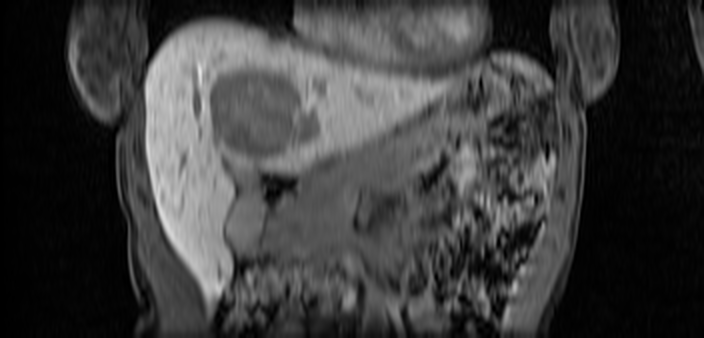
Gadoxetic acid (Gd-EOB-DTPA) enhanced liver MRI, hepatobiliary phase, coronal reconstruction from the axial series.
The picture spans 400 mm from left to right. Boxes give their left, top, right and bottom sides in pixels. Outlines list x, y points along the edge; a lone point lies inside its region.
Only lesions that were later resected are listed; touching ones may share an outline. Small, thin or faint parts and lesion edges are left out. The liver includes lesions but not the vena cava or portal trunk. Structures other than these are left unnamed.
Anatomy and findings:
- Liver: outline (193, 21) (250, 26) (271, 48) (313, 48) (315, 63) (366, 63) (369, 74) (426, 74) (429, 85) (447, 85) (444, 94) (399, 120) (390, 136) (317, 157) (292, 173) (263, 173) (260, 163) (225, 163) (235, 188) (223, 217) (223, 241) (233, 262) (227, 289) (210, 311) (204, 310) (198, 281) (158, 215) (144, 135) (148, 64) (167, 37)
- Focal liver lesion: left=210, top=63, right=303, bottom=157; longest diameter 61 mm here; darker than the surrounding parenchyma